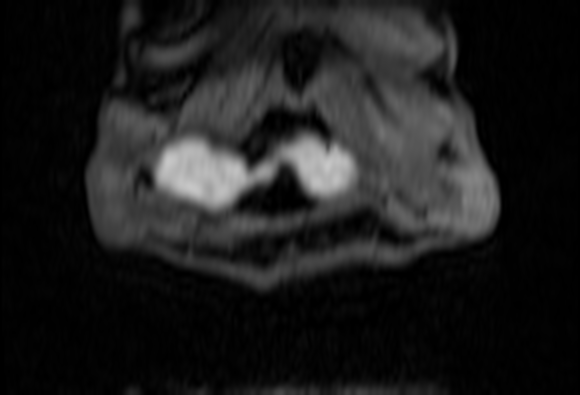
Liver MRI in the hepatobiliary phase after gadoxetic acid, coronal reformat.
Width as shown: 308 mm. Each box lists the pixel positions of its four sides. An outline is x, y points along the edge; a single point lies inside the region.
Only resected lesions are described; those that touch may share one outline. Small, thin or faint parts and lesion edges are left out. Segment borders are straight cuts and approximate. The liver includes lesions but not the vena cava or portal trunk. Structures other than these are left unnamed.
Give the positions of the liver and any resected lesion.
The liver occupies left=158, top=145, right=271, bottom=203 and left=282, top=138, right=351, bottom=190.
No lesion that was later resected is cut by this slice.